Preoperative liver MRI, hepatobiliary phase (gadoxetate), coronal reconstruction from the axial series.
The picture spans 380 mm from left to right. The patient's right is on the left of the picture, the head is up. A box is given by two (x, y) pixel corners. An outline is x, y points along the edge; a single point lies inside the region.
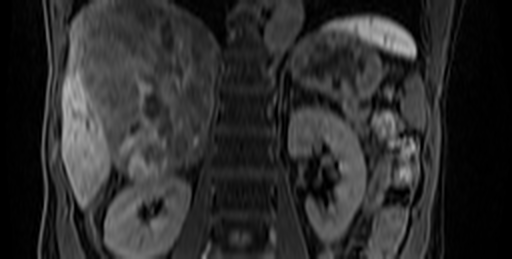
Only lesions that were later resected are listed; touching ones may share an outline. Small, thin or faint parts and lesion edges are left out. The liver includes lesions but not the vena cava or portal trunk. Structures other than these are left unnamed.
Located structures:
- Liver: outline (88, 0) (171, 0) (207, 29) (217, 57) (217, 75) (211, 86) (215, 90) (211, 132) (193, 150) (195, 156) (185, 168) (171, 173) (170, 181) (135, 181) (121, 173) (113, 161) (109, 176) (84, 209) (74, 183) (66, 176) (60, 102) (70, 55) (70, 25) and outline (337, 16) (388, 16) (390, 20) (406, 28) (410, 36) (415, 37) (413, 59) (397, 56) (385, 44) (365, 44) (362, 39) (346, 35) (344, 31) (320, 31)
- Spleen: outline (411, 77) (421, 78) (423, 108) (425, 110) (425, 124) (423, 128) (416, 128) (416, 126) (412, 124) (406, 116) (404, 116) (404, 110) (402, 108) (406, 95) (406, 82)
- Focal liver lesion: outline (104, 0) (157, 0) (190, 12) (201, 21) (209, 51) (215, 53) (207, 140) (164, 177) (129, 177) (116, 168) (104, 140) (106, 110) (94, 108) (94, 94) (82, 83) (82, 9); 142 mm across on this slice; darker than the surrounding parenchyma